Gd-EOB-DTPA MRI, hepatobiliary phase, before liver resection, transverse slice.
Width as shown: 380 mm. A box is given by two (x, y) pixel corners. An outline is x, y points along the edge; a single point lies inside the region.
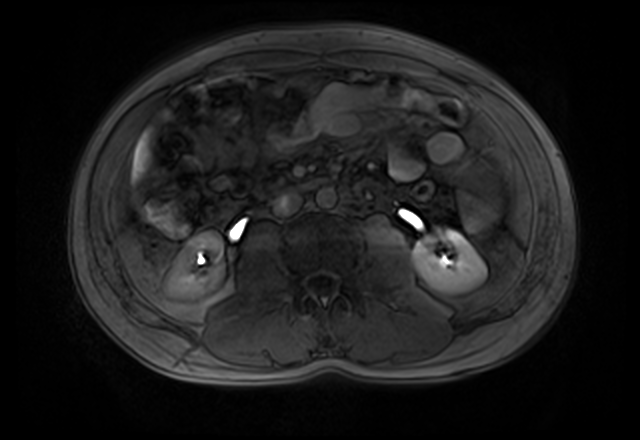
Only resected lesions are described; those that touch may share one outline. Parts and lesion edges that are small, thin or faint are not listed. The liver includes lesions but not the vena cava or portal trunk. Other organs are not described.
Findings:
- Spleen: outline (458, 188) (463, 188) (470, 196) (479, 200) (488, 208) (495, 210) (497, 214) (495, 223) (477, 231) (466, 229) (460, 217) (460, 206) (456, 197) (456, 190)
- Right paraspinal muscle group: outline (280, 310) (291, 310) (294, 322) (302, 318) (319, 322) (319, 349) (301, 365) (234, 365) (233, 361) (214, 355) (212, 348) (206, 345) (206, 330) (214, 322) (265, 316) (266, 312)
- Left paraspinal muscle group: outline (366, 302) (381, 302) (382, 306) (396, 312) (443, 320) (453, 326) (453, 339) (449, 347) (425, 359) (410, 359) (397, 365) (392, 365) (387, 359) (356, 363) (342, 351) (342, 342) (336, 341) (332, 328) (340, 316) (365, 316)
No resected lesion lies on this slice.